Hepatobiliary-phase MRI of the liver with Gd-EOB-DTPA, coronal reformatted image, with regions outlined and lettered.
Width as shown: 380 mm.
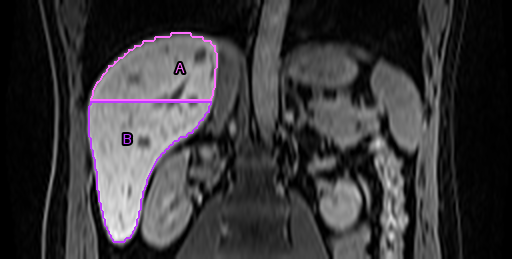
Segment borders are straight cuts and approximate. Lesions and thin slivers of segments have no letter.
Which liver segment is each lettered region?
A: segment VII (right posterior section, superior)
B: segment VI (right posterior section, inferior)